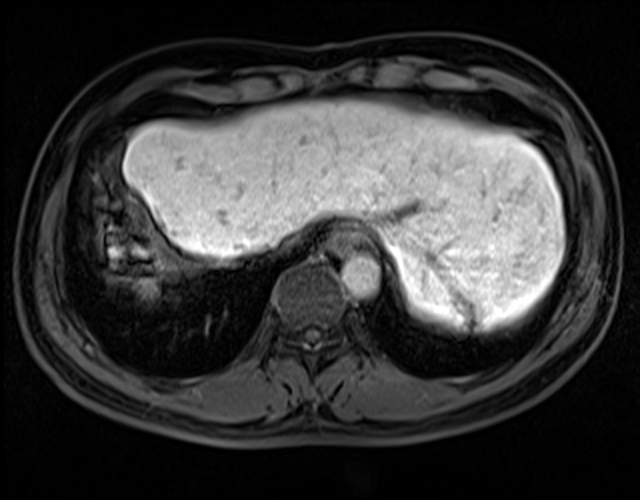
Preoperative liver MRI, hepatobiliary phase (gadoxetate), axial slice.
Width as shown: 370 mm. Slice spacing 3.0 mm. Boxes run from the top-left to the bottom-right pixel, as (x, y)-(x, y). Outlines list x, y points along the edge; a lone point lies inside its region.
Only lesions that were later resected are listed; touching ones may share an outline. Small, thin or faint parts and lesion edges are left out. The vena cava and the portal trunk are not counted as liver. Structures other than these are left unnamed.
The liver lies at outline (346, 100) (513, 134) (543, 158) (557, 190) (561, 255) (545, 287) (511, 321) (474, 329) (418, 309) (402, 287) (400, 264) (386, 238) (361, 217) (318, 213) (275, 241) (233, 255) (210, 255) (178, 245) (142, 192) (126, 179) (128, 146) (148, 124) (219, 126) (274, 106).
No resected lesion lies on this slice.